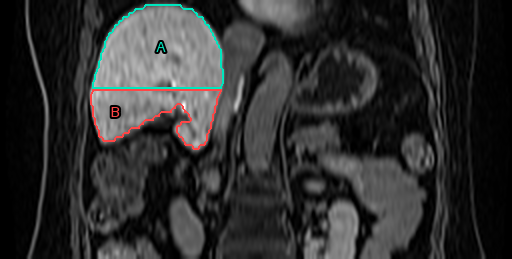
Hepatobiliary-phase MRI of the liver with Gd-EOB-DTPA, coronal reformat, with regions outlined and lettered.
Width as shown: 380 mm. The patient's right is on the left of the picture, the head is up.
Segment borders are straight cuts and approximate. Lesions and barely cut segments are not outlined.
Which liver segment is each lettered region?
A: segment 8
B: segment 5